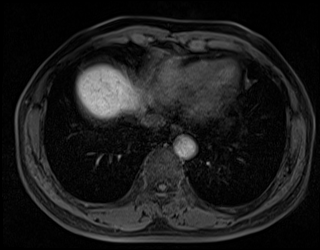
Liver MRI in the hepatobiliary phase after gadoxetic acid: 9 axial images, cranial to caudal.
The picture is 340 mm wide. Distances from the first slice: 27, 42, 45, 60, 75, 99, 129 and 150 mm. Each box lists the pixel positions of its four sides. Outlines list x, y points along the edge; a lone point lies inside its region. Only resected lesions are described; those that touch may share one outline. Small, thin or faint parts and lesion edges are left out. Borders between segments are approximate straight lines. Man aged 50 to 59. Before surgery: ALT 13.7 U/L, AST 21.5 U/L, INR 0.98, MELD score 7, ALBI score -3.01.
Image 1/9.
Shows Couinaud segments IV and VIII.
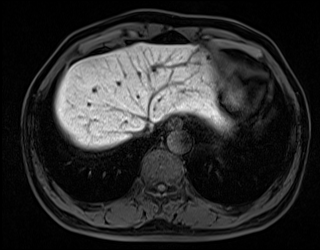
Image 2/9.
Shows Couinaud segments II, IV, VII and VIII.
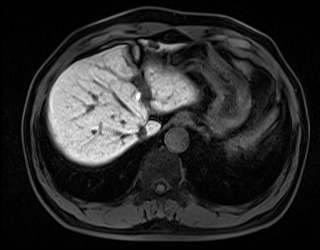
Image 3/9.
Shows Couinaud segments I, III, IV, VII and VIII. Focal liver lesion at left=147, top=41, right=159, bottom=49, located in Couinaud segment III, 15 mm across on this slice.
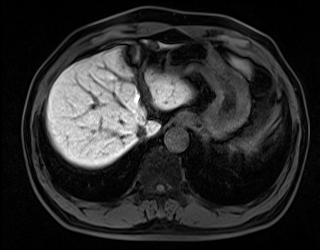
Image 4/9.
Shows Couinaud segments I, III, IV, VII and VIII. Focal liver lesion at left=148, top=40, right=158, bottom=48, lying in Couinaud segment III, measuring 13 mm on this slice, hypointense to the surrounding liver.
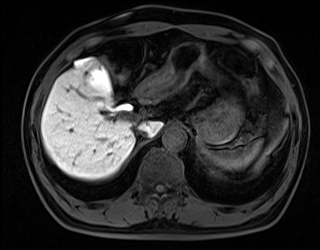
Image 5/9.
Shows Couinaud segments I, VII and VIII.
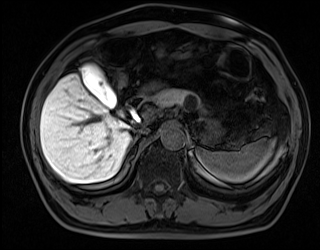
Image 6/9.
Shows Couinaud segments V and VI.
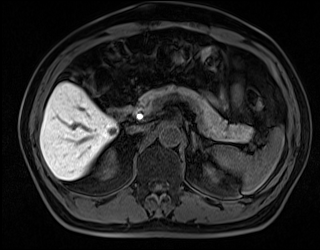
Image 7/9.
Shows Couinaud segments V and VI.
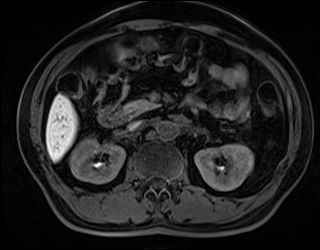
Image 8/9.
Shows the liver.
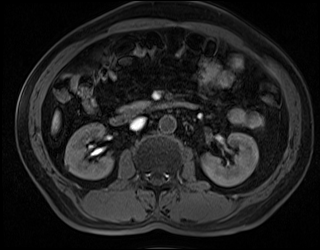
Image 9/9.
Shows the liver.
Overall: focal liver lesion in Couinaud segments II and III, up to 17 mm across; later resected. Pathology after resection: hepatocellular carcinoma. Non-tumoral liver on pathology: fibrosis or cirrhosis.
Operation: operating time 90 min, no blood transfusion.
No post-hepatectomy liver failure of grade B or C was recorded.